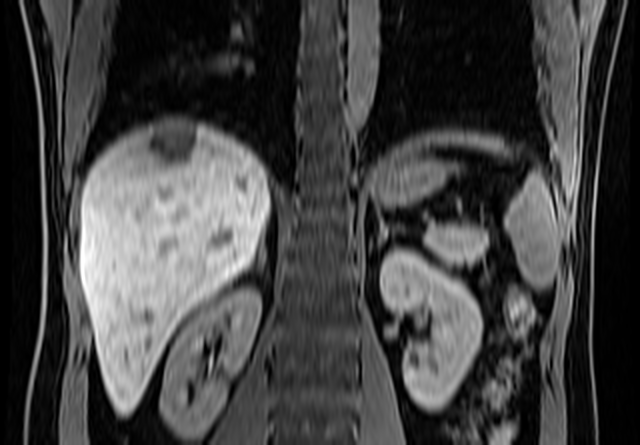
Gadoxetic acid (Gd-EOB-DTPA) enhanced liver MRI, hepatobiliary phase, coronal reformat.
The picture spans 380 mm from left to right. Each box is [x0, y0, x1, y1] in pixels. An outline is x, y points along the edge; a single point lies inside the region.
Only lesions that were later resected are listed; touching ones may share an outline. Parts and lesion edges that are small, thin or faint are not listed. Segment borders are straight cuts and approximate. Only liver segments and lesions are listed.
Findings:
- S6: outline 82,238 257,238 247,266 228,282 223,282 211,297 195,302 175,324 130,414 118,413 104,382 92,314 80,271
- S7: outline 163,116 204,121 214,131 233,137 257,158 269,193 258,237 82,237 82,212 108,147 129,131 137,131 147,121 161,121
- S8: outline 99,157 103,157 103,165 99,166 97,168 97,180 93,183 93,190 87,205 83,208 83,211 82,211 82,198 84,195 84,188 92,168 96,165
- Hepatic lesion: outline 163,116 186,116 188,121 201,122 195,132 195,150 186,166 154,165 156,158 148,150 150,127 146,122 161,121; located in S7; longest diameter 38 mm here; hypointense to the surrounding liver